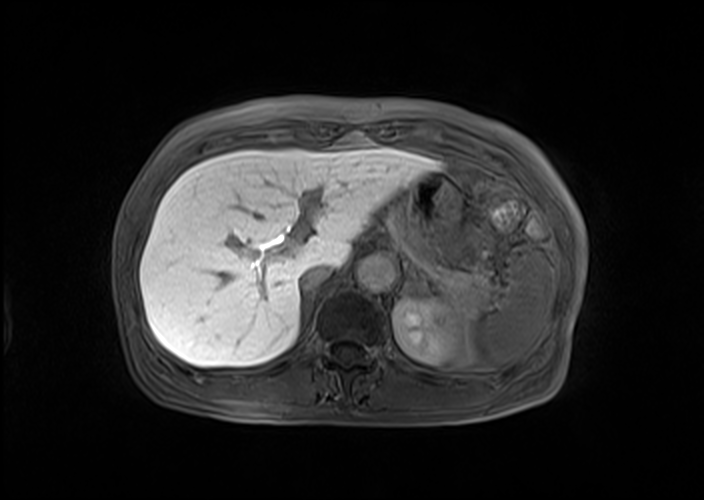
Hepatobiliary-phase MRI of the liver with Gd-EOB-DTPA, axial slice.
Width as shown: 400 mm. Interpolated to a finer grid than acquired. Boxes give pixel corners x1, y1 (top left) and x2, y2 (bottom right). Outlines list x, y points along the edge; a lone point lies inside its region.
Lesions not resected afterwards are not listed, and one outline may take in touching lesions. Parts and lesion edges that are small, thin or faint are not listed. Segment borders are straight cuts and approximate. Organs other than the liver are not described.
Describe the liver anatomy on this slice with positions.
Segment I lies at (318, 252). Segment III is seen at (349, 185). Segment IV: (268, 181). Segment VII: (209, 318). Segment VIII is seen at (201, 225).
No lesion that was later resected is cut by this slice.